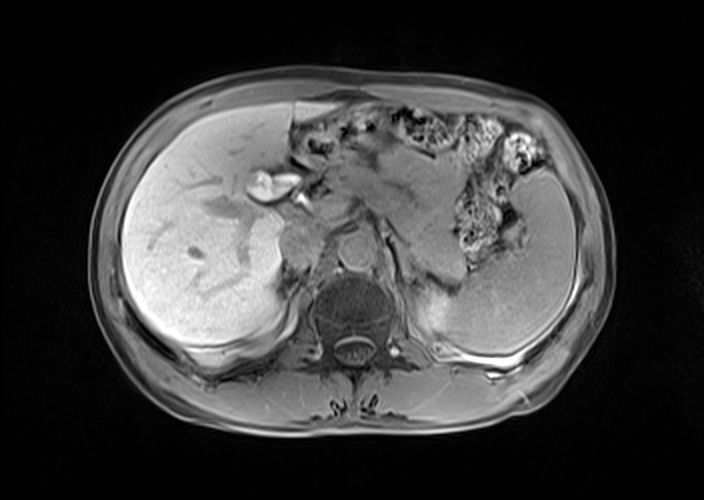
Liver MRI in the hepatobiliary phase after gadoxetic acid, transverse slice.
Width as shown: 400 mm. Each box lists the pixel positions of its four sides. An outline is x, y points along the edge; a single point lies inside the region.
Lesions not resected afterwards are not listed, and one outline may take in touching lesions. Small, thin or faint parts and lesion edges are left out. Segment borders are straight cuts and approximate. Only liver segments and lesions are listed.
{"segment III": "outline (292, 102) (341, 102) (341, 105) (307, 121) (292, 121)", "segment IV": "outline (280, 102) (291, 106) (287, 155) (277, 163) (256, 167) (247, 174) (245, 181) (184, 131) (192, 122) (220, 110)", "segment V": "outline (180, 132) (191, 136) (235, 174) (248, 198) (285, 220) (279, 241) (128, 279) (122, 255) (126, 210) (152, 162)", "segment VI": "outline (274, 242) (279, 242) (281, 248) (281, 269) (273, 276) (273, 291) (279, 305) (245, 337) (229, 343) (186, 345) (162, 333) (134, 303) (128, 280)"}
No resected lesion lies on this slice.